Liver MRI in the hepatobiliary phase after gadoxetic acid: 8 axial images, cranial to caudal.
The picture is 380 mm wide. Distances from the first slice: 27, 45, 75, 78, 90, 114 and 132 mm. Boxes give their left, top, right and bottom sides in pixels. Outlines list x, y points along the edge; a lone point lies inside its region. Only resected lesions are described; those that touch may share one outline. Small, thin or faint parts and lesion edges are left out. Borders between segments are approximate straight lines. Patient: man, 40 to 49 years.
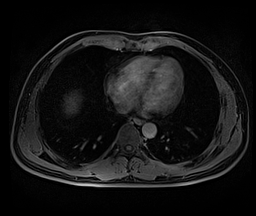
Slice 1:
Cuts segment 8.
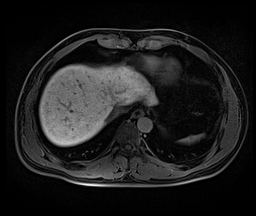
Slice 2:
Cuts segments 2, 4, 7 and 8.
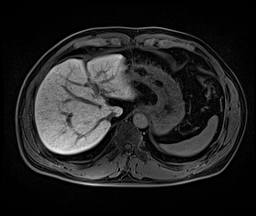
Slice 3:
Cuts segments 1, 2, 4, 7 and 8.
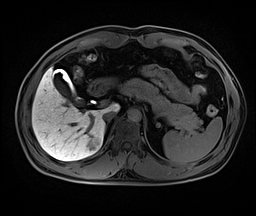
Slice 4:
Cuts segments 1, 5 and 6. Liver lesion at left=86, top=138, right=100, bottom=150, lying in segment 6, measuring 25 mm on this slice, hypointense to the surrounding liver.
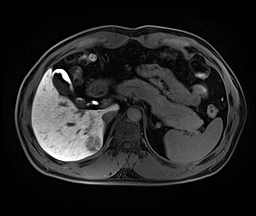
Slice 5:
Cuts segments 1, 5 and 6. Liver lesion at left=85, top=136, right=100, bottom=152, located in segment 6, 27 mm across on this slice, hypointense relative to the liver.
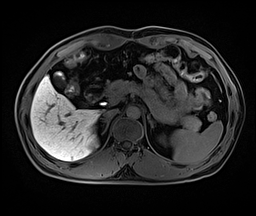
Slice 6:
Cuts segments 5 and 6. Liver lesion at left=87, top=138, right=98, bottom=149, lying in segment 6, 23 mm across on this slice, hypointense to the surrounding liver.
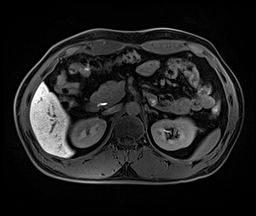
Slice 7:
Cuts segments 5 and 6.
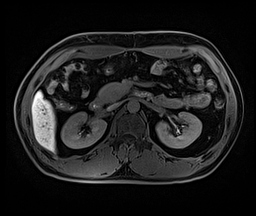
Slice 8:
Cuts the liver.
Impression: liver lesion in segment 6, up to 28 mm across; later resected. Histology of the resected specimen: hepatocellular carcinoma. Pathology of the surrounding liver: fibrosis or cirrhosis.